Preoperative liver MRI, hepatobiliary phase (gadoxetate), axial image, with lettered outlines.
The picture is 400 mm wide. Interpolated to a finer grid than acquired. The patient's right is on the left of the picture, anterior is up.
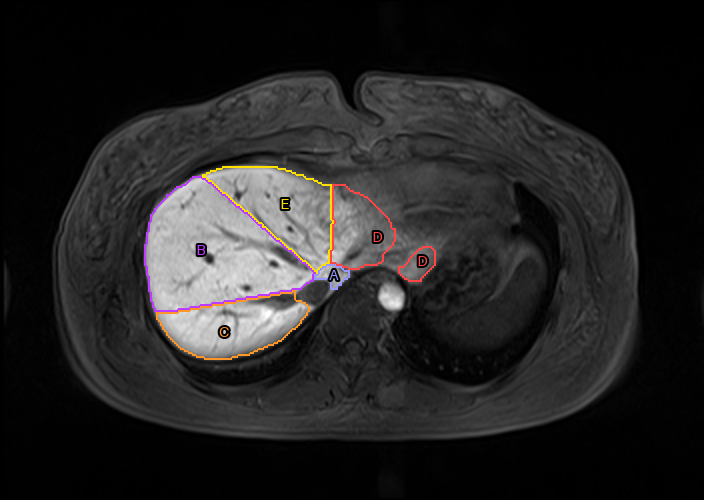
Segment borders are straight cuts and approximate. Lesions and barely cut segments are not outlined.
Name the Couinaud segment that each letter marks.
A: Couinaud segment I
B: Couinaud segment VIII
C: Couinaud segment VII
D: Couinaud segment II
E: Couinaud segment IV